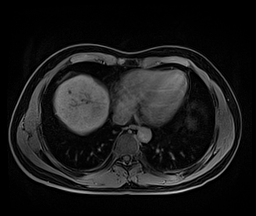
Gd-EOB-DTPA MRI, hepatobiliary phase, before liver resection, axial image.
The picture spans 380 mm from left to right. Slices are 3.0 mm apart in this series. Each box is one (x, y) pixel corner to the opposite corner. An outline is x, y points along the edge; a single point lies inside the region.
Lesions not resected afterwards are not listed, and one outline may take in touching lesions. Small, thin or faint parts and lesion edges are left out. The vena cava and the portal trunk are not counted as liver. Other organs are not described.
{"liver": "(54, 75) to (108, 133)"}
No lesion that was later resected is cut by this slice.